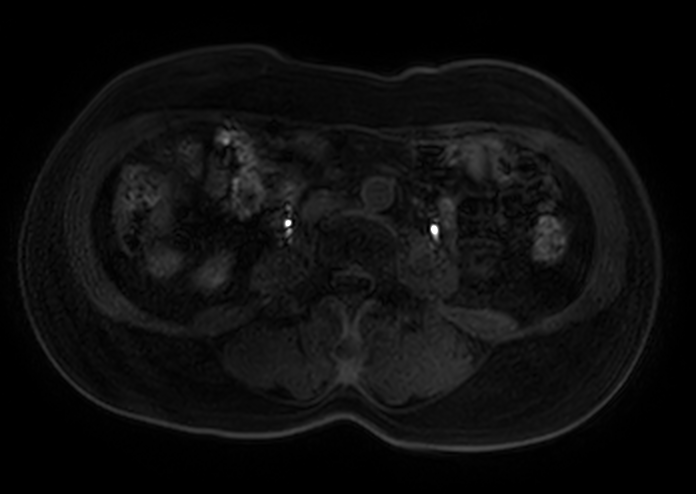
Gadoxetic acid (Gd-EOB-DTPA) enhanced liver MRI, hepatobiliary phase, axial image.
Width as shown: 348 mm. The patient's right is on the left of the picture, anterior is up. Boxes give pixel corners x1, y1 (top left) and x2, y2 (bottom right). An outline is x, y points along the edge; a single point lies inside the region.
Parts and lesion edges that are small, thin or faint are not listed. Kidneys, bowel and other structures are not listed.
On this slice:
- Right paraspinal muscle group: outline 312,310 333,330 335,341 325,350 329,377 315,388 311,397 296,397 277,381 273,387 256,385 236,373 224,359 228,338 248,324 283,330 294,324 309,324
- Left paraspinal muscle group: outline 424,310 441,316 463,334 473,369 459,383 433,395 414,393 403,403 388,403 368,383 372,354 368,332 364,331 364,316 381,318 398,332 411,332 422,323